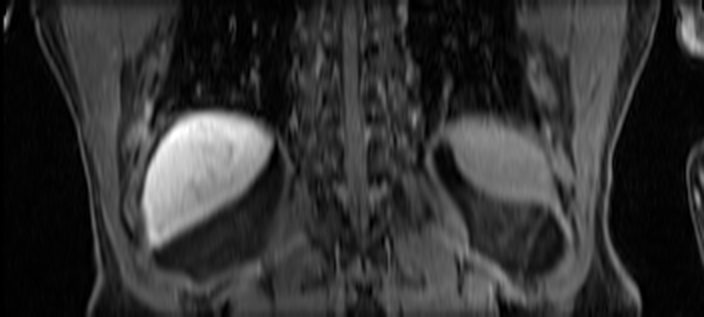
Hepatobiliary-phase MRI of the liver with Gd-EOB-DTPA, coronal reformat.
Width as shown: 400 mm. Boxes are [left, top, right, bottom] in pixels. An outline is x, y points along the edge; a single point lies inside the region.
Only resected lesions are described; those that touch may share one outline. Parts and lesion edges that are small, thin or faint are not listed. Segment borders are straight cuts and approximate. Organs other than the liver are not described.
Segment 6 is seen at outline 163,142 269,143 269,146 265,162 234,200 227,200 202,221 195,221 185,231 177,231 166,242 151,242 146,225 144,186 152,159. Segment 7 occupies outline 201,111 214,111 217,116 242,116 245,122 253,122 253,125 258,127 265,137 269,138 269,142 164,141 164,138 173,127 178,125 178,122 184,122 187,116 198,116.
No resected lesion lies on this slice.